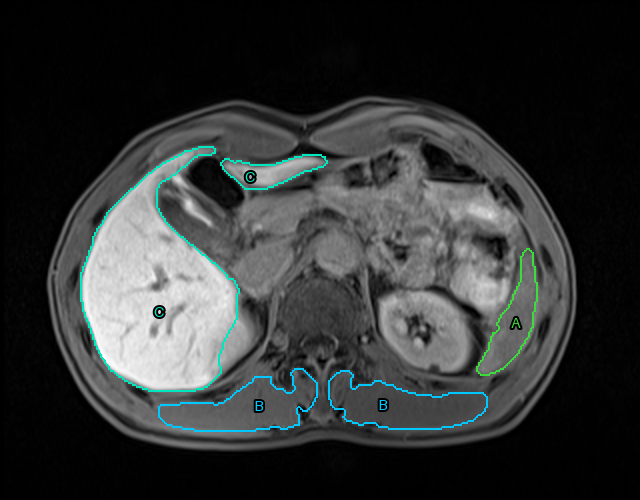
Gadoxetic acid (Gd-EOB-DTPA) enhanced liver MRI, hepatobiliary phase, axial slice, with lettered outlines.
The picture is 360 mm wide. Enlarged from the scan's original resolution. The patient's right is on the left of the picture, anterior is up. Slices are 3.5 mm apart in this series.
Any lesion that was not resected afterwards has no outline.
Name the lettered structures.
A: spleen
B: paraspinal muscle group
C: liver